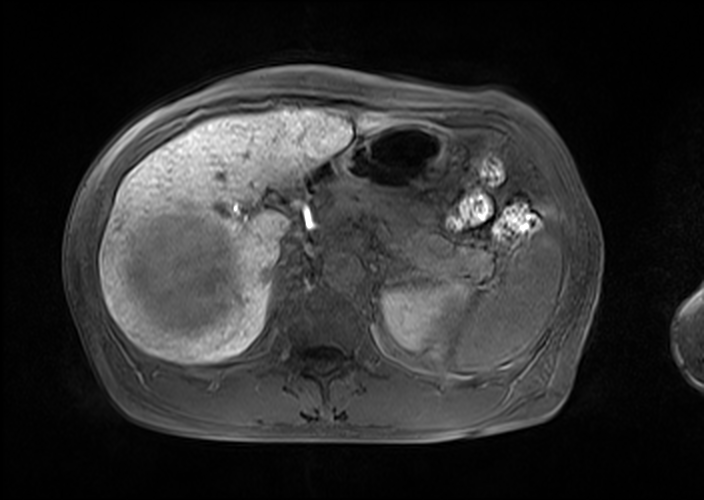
Gd-EOB-DTPA MRI, hepatobiliary phase, before liver resection, axial image.
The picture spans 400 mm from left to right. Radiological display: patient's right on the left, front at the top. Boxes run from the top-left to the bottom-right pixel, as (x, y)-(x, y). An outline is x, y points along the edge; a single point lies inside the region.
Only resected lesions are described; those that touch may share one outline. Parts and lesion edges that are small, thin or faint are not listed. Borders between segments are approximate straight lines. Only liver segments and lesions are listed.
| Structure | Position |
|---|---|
| Couinaud segment III | outline (362, 112) (387, 112) (394, 118) (421, 118) (421, 121) (419, 123) (388, 123) (366, 133) (361, 139) (352, 139) (352, 124) (356, 119) (354, 116) (359, 116) |
| Couinaud segment IV | outline (282, 108) (327, 110) (347, 116) (349, 135) (335, 155) (309, 171) (290, 177) (279, 187) (272, 187) (276, 184) (246, 114) (263, 114) |
| Couinaud segment V | outline (236, 114) (245, 114) (275, 184) (265, 192) (267, 201) (289, 220) (289, 227) (277, 243) (254, 231) (155, 159) (146, 159) (184, 130) (210, 118) |
| Couinaud segment VI | outline (148, 158) (254, 232) (277, 244) (279, 257) (271, 270) (271, 311) (259, 335) (231, 361) (172, 363) (150, 355) (130, 341) (104, 307) (98, 283) (98, 260) (116, 203) (116, 192) (124, 176) |
| liver lesion | (118, 212)-(243, 335); in Couinaud segment VI; longest diameter 79 mm here; darker than the surrounding parenchyma |